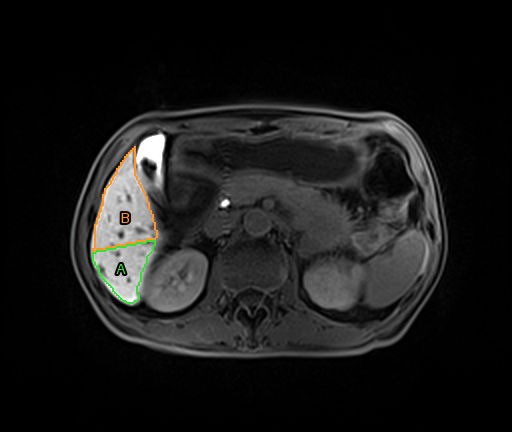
Hepatobiliary-phase MRI of the liver with Gd-EOB-DTPA, axial slice, with regions outlined and lettered.
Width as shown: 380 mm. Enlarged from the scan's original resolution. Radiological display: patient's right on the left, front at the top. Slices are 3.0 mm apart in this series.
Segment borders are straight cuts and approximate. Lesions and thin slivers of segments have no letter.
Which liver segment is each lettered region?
A: segment VI (right posterior section, inferior)
B: segment V (right anterior section, inferior)